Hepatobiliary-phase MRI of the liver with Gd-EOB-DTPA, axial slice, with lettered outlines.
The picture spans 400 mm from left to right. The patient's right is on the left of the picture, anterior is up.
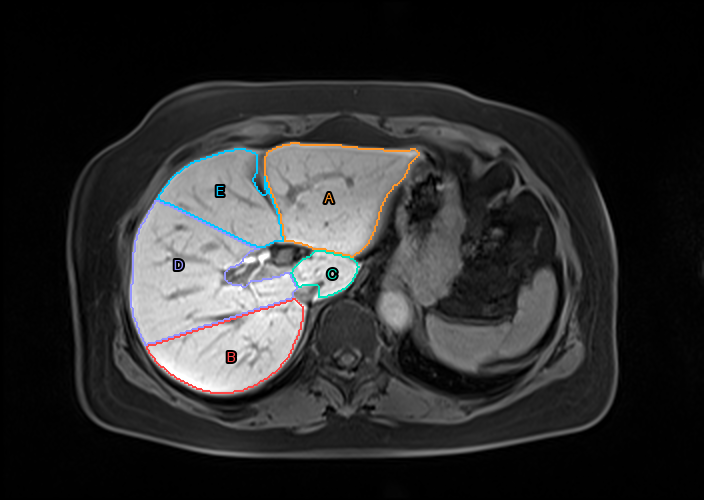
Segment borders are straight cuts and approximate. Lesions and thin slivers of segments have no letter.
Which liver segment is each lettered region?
A: S3
B: S6
C: S1
D: S5
E: S4